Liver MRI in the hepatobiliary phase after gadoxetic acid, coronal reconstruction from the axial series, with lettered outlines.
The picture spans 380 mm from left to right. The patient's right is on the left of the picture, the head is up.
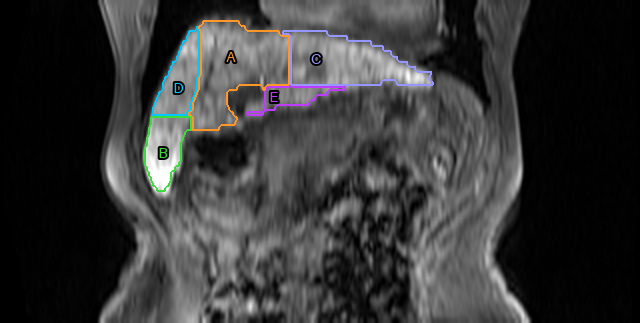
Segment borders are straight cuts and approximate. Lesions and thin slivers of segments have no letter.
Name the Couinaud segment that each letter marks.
A: S4
B: S5
C: S2
D: S8
E: S3